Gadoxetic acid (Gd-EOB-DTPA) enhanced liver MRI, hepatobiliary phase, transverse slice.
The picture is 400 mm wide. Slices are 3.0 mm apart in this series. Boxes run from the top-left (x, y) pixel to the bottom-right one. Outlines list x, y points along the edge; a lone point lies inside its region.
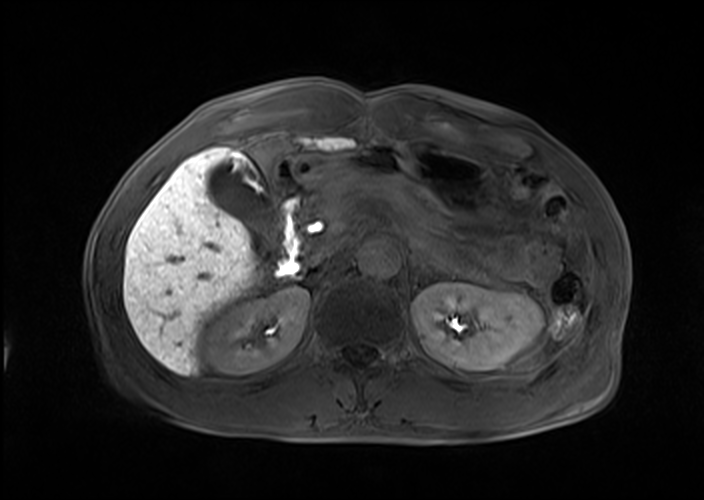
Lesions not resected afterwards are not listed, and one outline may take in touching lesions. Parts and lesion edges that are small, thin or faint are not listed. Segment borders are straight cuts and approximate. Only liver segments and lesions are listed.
{"segment III": "outline 326,136 353,138 357,142 357,147 355,149 342,149 341,151 318,151 317,149 306,149 296,141 296,138 325,138", "segment IV": "outline 212,146 229,146 229,151 219,160 219,163 216,163 213,167 210,167 200,152 202,150 207,150", "segment V": "outline 194,154 201,154 211,170 207,197 239,220 249,232 253,259 259,264 259,271 255,281 245,289 130,233 142,210 170,174", "segment VI": "outline 130,234 243,288 235,299 214,309 197,332 195,353 199,377 184,377 162,365 134,333 124,309 124,252"}
No lesion that was later resected is cut by this slice.